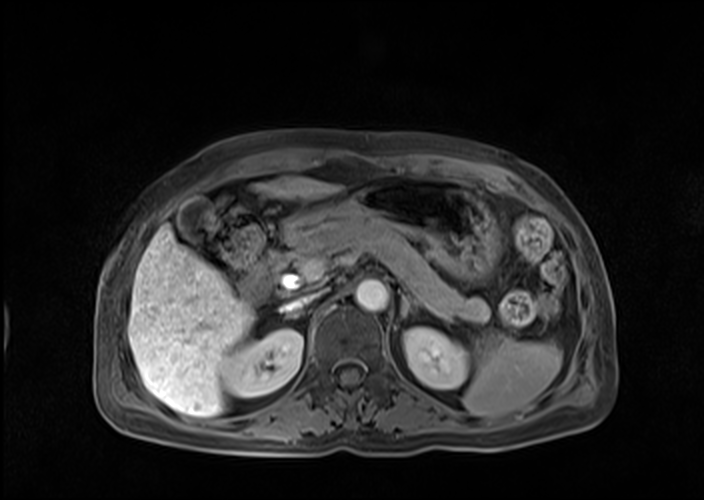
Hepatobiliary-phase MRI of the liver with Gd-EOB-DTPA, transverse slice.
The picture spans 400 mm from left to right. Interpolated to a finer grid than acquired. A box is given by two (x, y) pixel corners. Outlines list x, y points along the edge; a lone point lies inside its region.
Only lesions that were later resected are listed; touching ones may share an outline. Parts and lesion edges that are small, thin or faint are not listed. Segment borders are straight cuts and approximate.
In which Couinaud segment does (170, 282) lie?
Segment 5.
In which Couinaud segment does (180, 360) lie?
Segment 6.
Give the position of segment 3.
Outline (290, 174) (300, 178) (311, 178) (316, 182) (325, 182) (330, 186) (343, 186) (345, 189) (331, 197) (284, 199) (283, 197) (270, 197) (248, 187) (258, 182) (267, 182) (272, 178) (289, 176).
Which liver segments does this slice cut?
Segments 3, 5 and 6.